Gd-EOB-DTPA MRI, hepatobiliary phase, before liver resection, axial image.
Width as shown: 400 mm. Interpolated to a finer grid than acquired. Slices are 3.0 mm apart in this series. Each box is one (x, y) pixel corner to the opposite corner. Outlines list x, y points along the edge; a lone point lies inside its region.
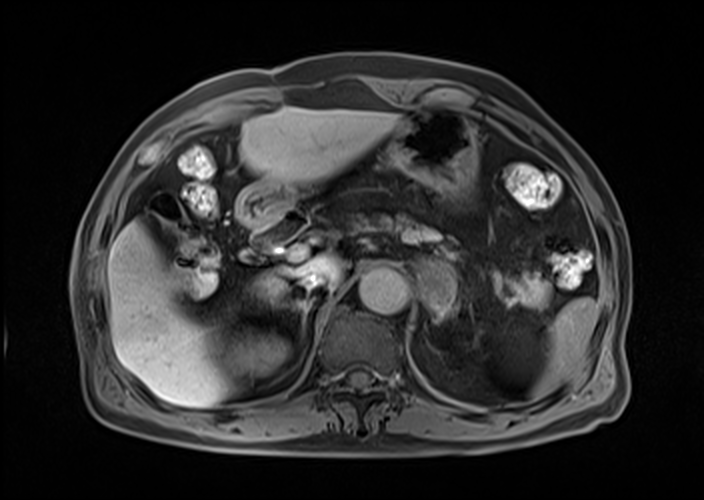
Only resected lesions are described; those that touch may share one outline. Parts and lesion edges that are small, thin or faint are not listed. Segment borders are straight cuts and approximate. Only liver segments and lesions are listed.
Segment 1: (328, 265). Segment 3 is seen at outline 284,104 312,110 367,110 401,115 385,135 378,137 351,163 321,177 284,181 254,171 240,155 244,120 275,112. Segment 5: outline 136,218 159,260 163,275 173,288 171,309 197,327 114,345 108,285 110,246. Segment 6: outline 200,326 211,328 213,359 233,388 231,397 213,409 180,407 158,399 137,375 124,367 114,351 114,346.
No lesion that was later resected is cut by this slice.